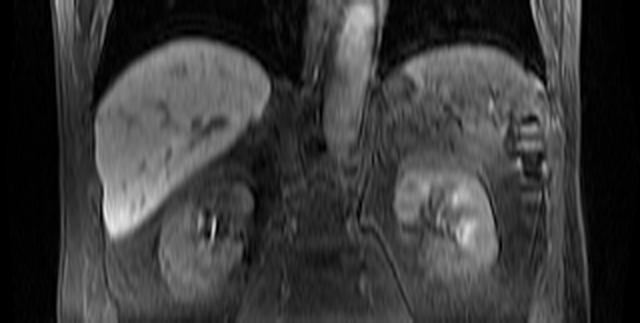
Gadoxetic acid (Gd-EOB-DTPA) enhanced liver MRI, hepatobiliary phase, coronal reconstruction from the axial series.
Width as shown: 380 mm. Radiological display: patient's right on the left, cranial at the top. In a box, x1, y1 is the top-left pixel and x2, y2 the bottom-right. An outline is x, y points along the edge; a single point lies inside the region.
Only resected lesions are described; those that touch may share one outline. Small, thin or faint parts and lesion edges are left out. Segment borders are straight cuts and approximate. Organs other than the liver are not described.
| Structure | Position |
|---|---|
| Couinaud segment VI | outline 103,101 263,101 263,104 259,114 245,122 225,150 219,150 204,166 198,166 196,171 184,176 136,226 131,226 120,236 113,236 106,225 104,188 96,165 96,117 |
| Couinaud segment VII | outline 173,40 214,40 228,50 240,50 261,66 269,82 267,99 106,100 128,66 151,50 171,45 |
No resected lesion lies on this slice.